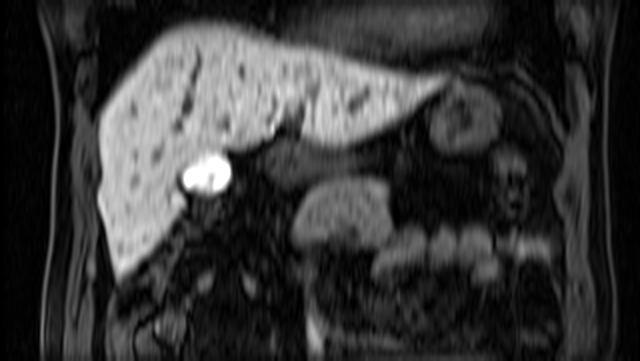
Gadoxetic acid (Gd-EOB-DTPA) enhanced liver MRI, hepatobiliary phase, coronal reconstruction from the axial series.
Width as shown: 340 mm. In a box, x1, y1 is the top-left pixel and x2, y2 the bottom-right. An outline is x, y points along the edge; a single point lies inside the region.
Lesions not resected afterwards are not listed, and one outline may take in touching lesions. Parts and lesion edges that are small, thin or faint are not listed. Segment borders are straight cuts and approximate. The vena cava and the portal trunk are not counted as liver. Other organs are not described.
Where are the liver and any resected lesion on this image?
Liver: outline 177,23 228,23 267,45 316,45 353,62 400,68 401,79 438,79 439,94 411,106 398,123 360,146 307,146 300,139 298,114 287,112 275,133 256,146 181,157 173,167 185,207 119,287 98,212 98,114 124,69.
This slice passes through no resected lesion.